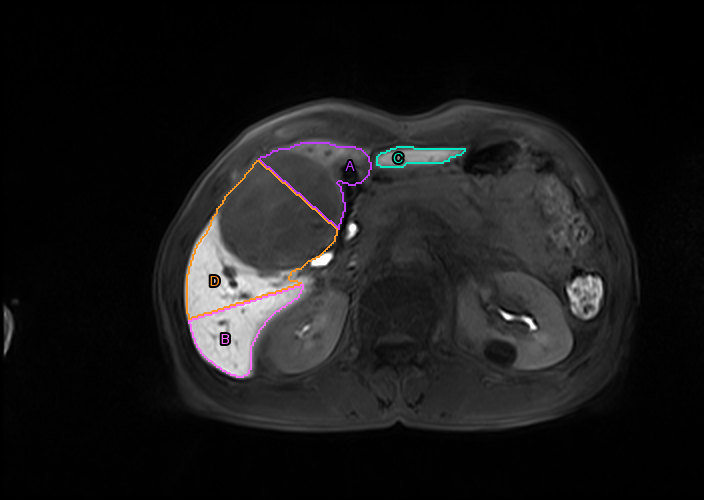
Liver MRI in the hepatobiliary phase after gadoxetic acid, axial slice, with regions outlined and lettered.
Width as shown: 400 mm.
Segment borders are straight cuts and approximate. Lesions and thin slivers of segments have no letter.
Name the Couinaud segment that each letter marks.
A: segment IV
B: segment VI
C: segment III
D: segment V